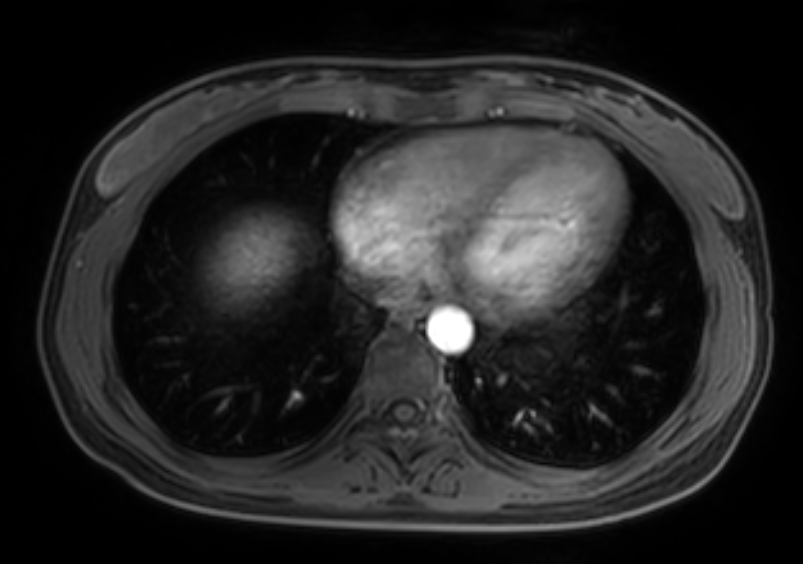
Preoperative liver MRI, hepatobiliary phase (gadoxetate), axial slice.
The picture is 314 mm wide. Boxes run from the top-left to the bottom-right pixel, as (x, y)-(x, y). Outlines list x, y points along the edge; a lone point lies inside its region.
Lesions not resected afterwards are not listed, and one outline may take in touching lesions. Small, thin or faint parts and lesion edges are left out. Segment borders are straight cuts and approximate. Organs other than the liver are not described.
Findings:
- Segment 8: outline (255, 225) (269, 227) (280, 234) (283, 261) (279, 270) (267, 280) (247, 288) (235, 288) (220, 274) (221, 255) (234, 234)
This slice passes through no resected lesion.